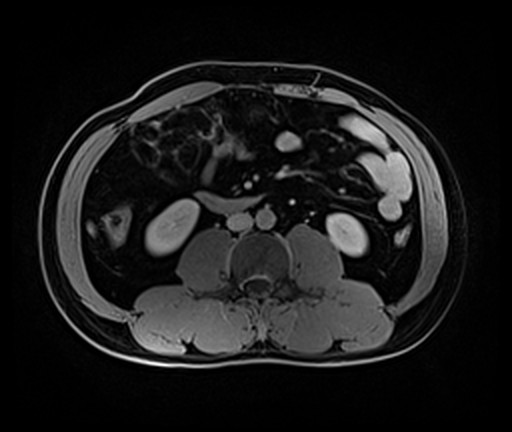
Liver MRI in the hepatobiliary phase after gadoxetic acid, axial image.
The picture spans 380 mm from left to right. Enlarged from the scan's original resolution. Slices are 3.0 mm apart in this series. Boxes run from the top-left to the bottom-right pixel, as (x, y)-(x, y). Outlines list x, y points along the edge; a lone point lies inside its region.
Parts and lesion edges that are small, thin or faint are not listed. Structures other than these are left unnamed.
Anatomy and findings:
- Right paraspinal muscle group (erector spinae): outline (208, 300) (231, 302) (234, 306) (245, 308) (251, 314) (251, 337) (247, 343) (225, 351) (204, 351) (191, 341) (186, 341) (185, 349) (181, 353) (160, 353) (144, 347) (134, 337) (134, 324) (146, 314) (176, 304)
- Left paraspinal muscle group (erector spinae): outline (280, 304) (303, 304) (310, 308) (320, 304) (379, 308) (393, 322) (393, 331) (383, 343) (365, 351) (344, 351) (339, 339) (334, 339) (321, 351) (298, 351) (272, 341) (274, 328) (270, 312)